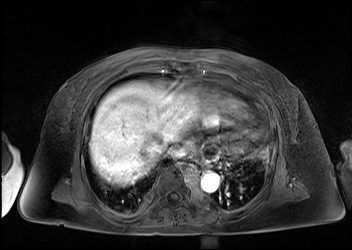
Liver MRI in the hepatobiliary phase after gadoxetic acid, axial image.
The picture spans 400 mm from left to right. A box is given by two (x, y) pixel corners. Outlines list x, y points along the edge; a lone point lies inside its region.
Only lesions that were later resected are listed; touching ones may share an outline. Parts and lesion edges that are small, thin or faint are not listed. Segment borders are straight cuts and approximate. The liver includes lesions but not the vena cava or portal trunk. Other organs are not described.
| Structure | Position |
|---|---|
| liver | outline (132, 83) (148, 85) (163, 93) (166, 97) (172, 93) (193, 96) (199, 103) (199, 108) (183, 126) (177, 139) (168, 140) (163, 138) (162, 136) (160, 138) (158, 141) (159, 147) (156, 156) (143, 170) (126, 179) (114, 179) (101, 171) (94, 160) (93, 149) (91, 147) (92, 128) (98, 107) (101, 103) (116, 88) |
This slice passes through no resected lesion.